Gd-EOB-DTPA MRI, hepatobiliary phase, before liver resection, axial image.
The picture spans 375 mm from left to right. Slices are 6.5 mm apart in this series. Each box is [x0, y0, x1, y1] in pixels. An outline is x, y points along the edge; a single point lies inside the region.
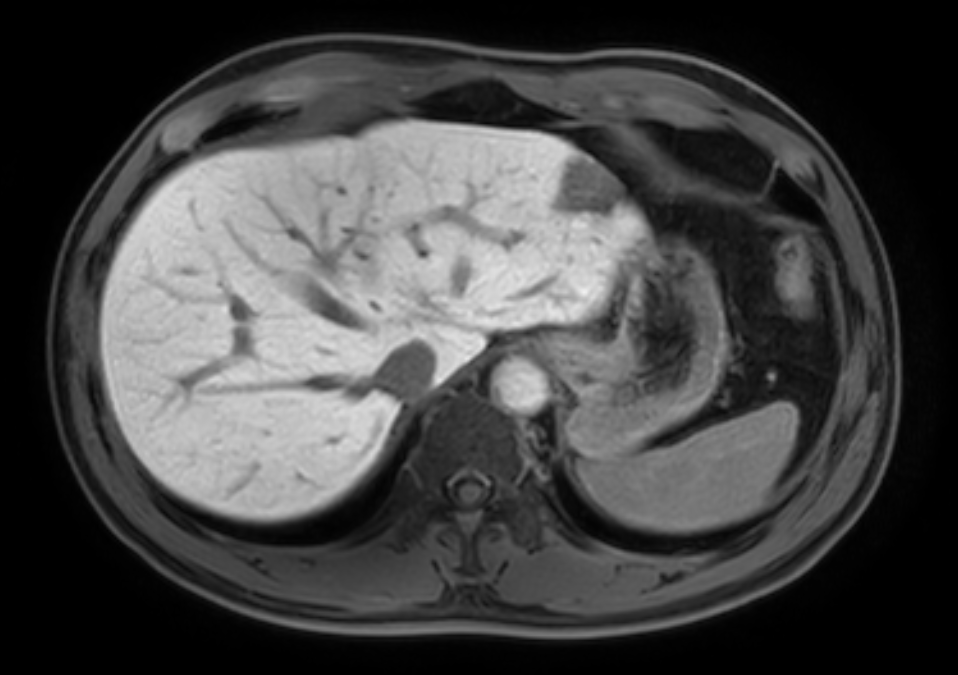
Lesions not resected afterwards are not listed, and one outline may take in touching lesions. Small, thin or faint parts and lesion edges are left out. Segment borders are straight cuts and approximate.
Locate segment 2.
Outline 409,120 538,132 559,139 616,176 622,189 619,198 642,230 593,312 571,322 488,332 439,316 403,324 352,138.
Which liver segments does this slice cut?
Segments 1, 2, 4, 7 and 8.
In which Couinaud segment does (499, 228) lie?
Segment 2.
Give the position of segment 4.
Outline 332,137 351,138 353,143 403,325 397,334 176,174 225,151.
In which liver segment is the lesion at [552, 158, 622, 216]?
Segment 2.
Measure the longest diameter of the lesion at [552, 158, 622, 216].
About 29 mm.
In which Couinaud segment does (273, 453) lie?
Segment 7.
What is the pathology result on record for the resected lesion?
Hepatocellular carcinoma.